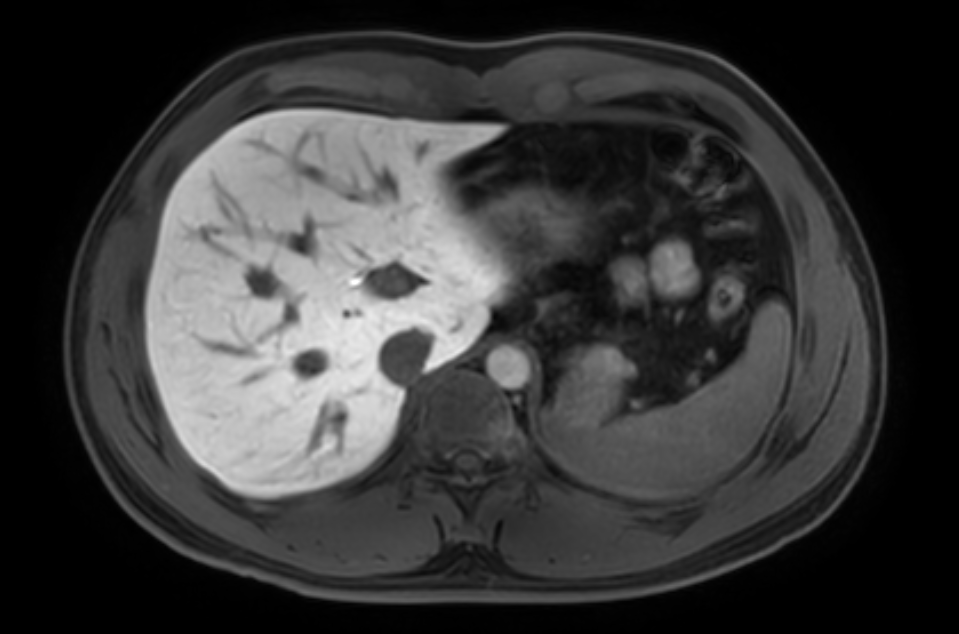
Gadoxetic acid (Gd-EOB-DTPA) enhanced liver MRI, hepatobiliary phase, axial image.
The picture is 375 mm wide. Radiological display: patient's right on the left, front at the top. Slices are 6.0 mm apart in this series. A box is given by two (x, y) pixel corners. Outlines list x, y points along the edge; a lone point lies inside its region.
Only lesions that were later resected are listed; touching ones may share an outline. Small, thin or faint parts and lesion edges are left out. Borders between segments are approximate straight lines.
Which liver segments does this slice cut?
Segments I, III, IV, VII and VIII.
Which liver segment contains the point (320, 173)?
Segment IV.
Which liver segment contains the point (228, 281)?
Segment VIII.
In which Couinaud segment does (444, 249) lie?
Segment III.
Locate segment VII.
Outline (192, 358) (378, 358) (380, 371) (403, 392) (403, 398) (383, 449) (358, 471) (310, 490) (249, 494) (226, 485) (185, 449) (162, 403) (151, 363).